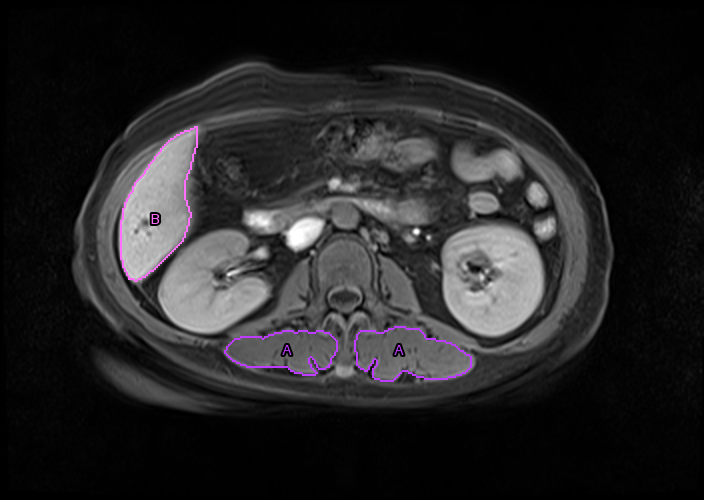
Hepatobiliary-phase MRI of the liver with Gd-EOB-DTPA, axial image, with regions outlined and lettered.
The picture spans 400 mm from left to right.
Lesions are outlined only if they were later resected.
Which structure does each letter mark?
A: paraspinal musculature
B: liver